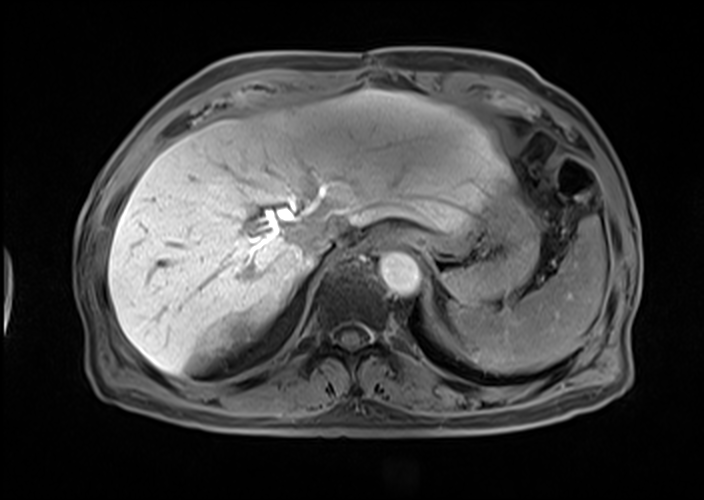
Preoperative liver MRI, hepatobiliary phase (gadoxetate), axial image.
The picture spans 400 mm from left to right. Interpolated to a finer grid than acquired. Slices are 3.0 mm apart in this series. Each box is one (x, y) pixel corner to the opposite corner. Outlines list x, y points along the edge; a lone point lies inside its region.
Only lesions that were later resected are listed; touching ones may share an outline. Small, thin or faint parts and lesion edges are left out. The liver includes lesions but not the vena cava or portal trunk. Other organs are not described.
Liver: outline 362,90 427,96 479,120 509,162 513,183 477,225 449,235 401,215 330,229 285,203 262,205 245,233 252,240 283,234 303,248 279,309 239,339 196,353 183,371 168,375 150,363 118,325 106,279 114,228 150,162 214,120 317,106. The spleen lies at outline 588,216 601,228 603,254 603,283 591,319 571,338 567,349 547,359 490,367 464,341 450,314 456,310 513,310 524,298 543,292 560,275 572,244 582,233 580,222.
No lesion that was later resected is cut by this slice.